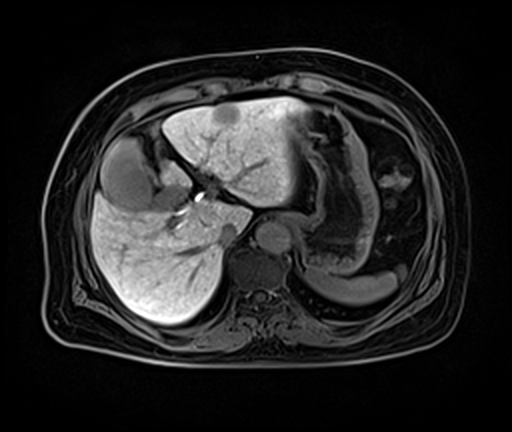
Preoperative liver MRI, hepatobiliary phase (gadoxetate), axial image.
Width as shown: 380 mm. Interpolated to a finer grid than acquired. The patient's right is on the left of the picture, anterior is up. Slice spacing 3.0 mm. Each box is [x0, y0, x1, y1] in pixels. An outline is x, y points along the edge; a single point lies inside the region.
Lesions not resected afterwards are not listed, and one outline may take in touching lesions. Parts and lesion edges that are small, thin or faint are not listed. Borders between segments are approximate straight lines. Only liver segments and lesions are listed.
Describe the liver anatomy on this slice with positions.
Segment I lies at [212, 202, 251, 231]. Segment III: [162, 98, 305, 205]. Segment IV occupies [162, 164, 189, 185]. Segment V: outline 98,194 112,206 126,212 169,214 169,221 174,226 179,224 188,212 194,210 213,214 215,221 221,226 221,231 215,243 102,271 92,247 92,214 94,200. Segment VI lies at outline 216,242 221,248 221,271 217,285 209,299 183,321 162,323 136,313 118,297 104,275 104,272 122,266. The hepatic lesion occupies [212, 104, 239, 125], located in segment III, 21 mm across on this slice, hypointense relative to the liver.